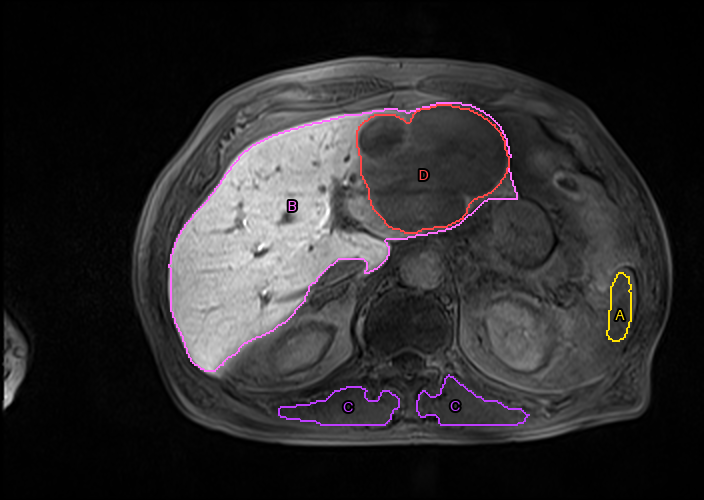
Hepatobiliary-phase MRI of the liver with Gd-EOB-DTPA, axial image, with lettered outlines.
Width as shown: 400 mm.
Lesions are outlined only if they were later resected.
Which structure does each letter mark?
A: spleen
B: liver
C: paraspinal musculature
D: hepatic lesion (later resected)